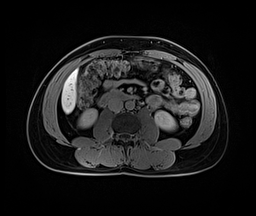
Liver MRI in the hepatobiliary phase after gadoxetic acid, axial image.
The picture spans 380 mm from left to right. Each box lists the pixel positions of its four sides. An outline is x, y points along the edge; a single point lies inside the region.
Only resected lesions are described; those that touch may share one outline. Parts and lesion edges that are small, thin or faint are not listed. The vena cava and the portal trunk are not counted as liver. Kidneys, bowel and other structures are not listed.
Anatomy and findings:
- Liver: outline (75, 70) (76, 70) (77, 72) (76, 73) (76, 79) (75, 80) (75, 101) (74, 102) (74, 106) (71, 111) (66, 112) (63, 109) (62, 106) (63, 88) (66, 80)
- Right paraspinal musculature: outline (107, 144) (108, 144) (112, 149) (117, 146) (121, 148) (123, 153) (121, 162) (116, 165) (106, 165) (100, 162) (93, 167) (89, 167) (83, 165) (77, 160) (76, 151) (78, 149) (97, 149) (102, 146) (105, 147)
- Left paraspinal musculature: outline (141, 147) (149, 152) (171, 151) (174, 154) (174, 160) (170, 165) (163, 168) (156, 168) (153, 165) (148, 167) (137, 167) (132, 162) (132, 159) (130, 156) (130, 149) (139, 149)
This slice passes through no resected lesion.